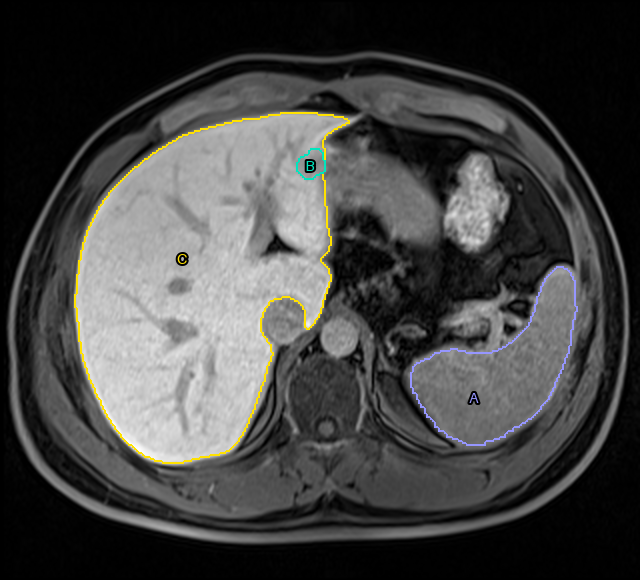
Gadoxetic acid (Gd-EOB-DTPA) enhanced liver MRI, hepatobiliary phase, axial image, with regions outlined and lettered.
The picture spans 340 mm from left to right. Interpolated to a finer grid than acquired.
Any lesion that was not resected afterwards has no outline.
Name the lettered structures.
A: spleen
B: focal liver lesion (later resected)
C: liver